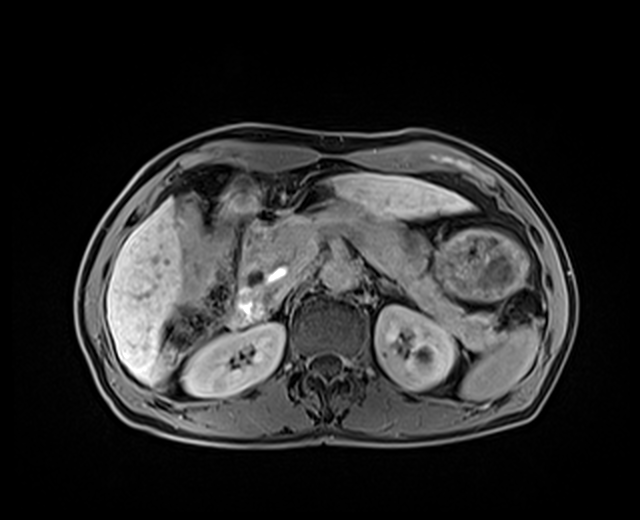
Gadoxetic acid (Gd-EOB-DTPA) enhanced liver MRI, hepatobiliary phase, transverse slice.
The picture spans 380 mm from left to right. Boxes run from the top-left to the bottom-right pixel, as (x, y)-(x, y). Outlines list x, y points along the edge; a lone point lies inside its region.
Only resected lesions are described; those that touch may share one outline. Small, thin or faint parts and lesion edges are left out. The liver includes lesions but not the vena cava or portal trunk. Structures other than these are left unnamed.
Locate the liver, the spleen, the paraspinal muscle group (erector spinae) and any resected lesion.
Liver: outline (170, 196) (175, 198) (173, 233) (181, 254) (183, 279) (177, 303) (173, 304) (175, 311) (163, 324) (163, 345) (155, 364) (157, 381) (153, 387) (148, 387) (128, 371) (112, 341) (108, 323) (108, 288) (124, 242) and outline (350, 172) (409, 176) (435, 182) (465, 196) (479, 206) (479, 211) (388, 221) (363, 207) (342, 201) (331, 185) (316, 185) (318, 180) (325, 180) (328, 176). The spleen occupies outline (522, 330) (533, 334) (535, 351) (515, 381) (497, 395) (466, 395) (462, 386) (468, 381) (468, 376) (502, 344) (507, 344) (510, 336). The right paraspinal muscle group (erector spinae) is seen at outline (280, 388) (296, 404) (296, 398) (303, 398) (304, 392) (317, 398) (319, 409) (311, 416) (315, 420) (313, 429) (307, 433) (296, 433) (291, 427) (284, 427) (279, 433) (234, 433) (190, 419) (192, 412) (255, 402). Left paraspinal muscle group (erector spinae): outline (368, 390) (381, 392) (412, 406) (445, 406) (461, 410) (463, 419) (427, 433) (368, 433) (344, 425) (344, 416) (332, 411) (328, 403) (330, 396) (347, 396) (352, 404) (361, 406).
No resected lesion lies on this slice.